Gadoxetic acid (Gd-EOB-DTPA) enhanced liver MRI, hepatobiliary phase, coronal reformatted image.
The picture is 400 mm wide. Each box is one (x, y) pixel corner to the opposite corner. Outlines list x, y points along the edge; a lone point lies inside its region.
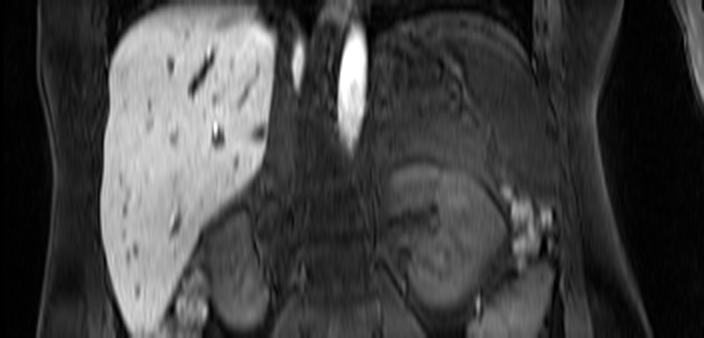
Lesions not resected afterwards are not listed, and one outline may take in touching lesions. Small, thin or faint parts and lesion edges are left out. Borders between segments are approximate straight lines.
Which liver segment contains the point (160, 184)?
Segment V.
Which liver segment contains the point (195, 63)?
Segment VIII.
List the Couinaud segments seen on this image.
Segments I, V and VIII.